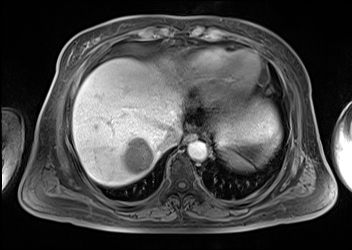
Gadoxetic acid (Gd-EOB-DTPA) enhanced liver MRI, hepatobiliary phase, axial image.
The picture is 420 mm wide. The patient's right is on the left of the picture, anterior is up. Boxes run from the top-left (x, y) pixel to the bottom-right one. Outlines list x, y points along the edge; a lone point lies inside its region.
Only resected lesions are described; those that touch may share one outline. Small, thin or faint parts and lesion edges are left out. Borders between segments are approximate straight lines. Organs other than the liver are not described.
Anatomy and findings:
- Couinaud segment II: outline 171,93 172,93 174,95 174,96 175,97 175,98 176,99 176,109 175,110 175,116 174,117 174,119 171,122 and outline 260,105 268,106 277,119 278,133 274,138 265,142 231,142 219,145 216,137 222,129 238,125 247,117 252,108
- Couinaud segment IV: outline 120,57 150,63 158,68 164,82 171,91 170,122 168,124 164,126 159,124 158,122 138,111 137,109 131,107 86,78 90,73 92,73 104,62
- Couinaud segment VII: outline 151,146 158,146 159,148 158,156 153,165 139,177 121,184 105,184 92,177 83,167 79,154
- Couinaud segment VIII: outline 86,79 162,126 164,132 160,143 158,145 150,146 79,153 76,149 73,133 73,110 77,93
- Liver lesion: outline 135,137 143,137 153,153 153,159 150,163 149,168 138,174 130,173 120,159 121,155 127,148 127,142; in Couinaud segment VII with extension into Couinaud segment VIII; measuring 47 mm on this slice; hypointense relative to the liver